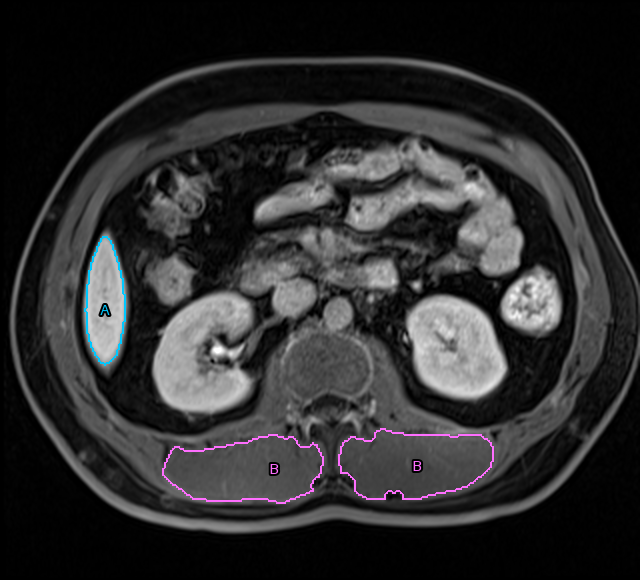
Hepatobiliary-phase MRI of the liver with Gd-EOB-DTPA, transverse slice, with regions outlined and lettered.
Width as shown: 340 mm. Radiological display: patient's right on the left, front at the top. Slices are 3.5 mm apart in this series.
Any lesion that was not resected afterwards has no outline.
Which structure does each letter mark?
A: liver
B: paraspinal musculature